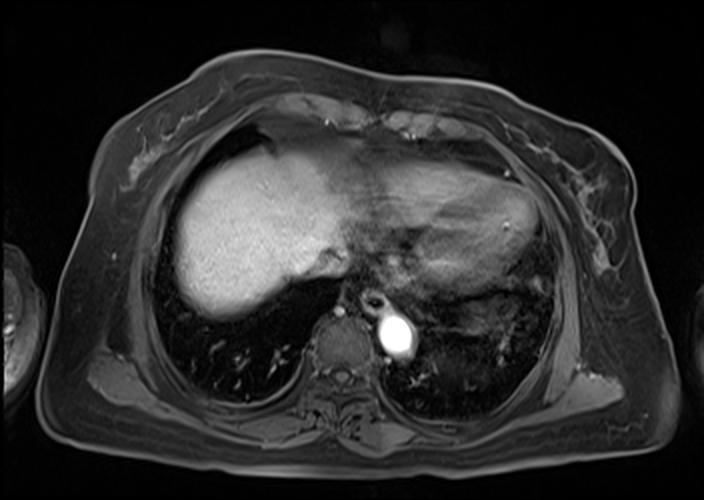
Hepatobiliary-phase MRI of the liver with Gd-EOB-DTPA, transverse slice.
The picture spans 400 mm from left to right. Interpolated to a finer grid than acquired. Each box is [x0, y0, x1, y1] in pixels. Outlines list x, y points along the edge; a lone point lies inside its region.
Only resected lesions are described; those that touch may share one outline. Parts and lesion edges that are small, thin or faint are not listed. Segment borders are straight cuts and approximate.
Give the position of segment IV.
Outline 290,152 313,160 329,186 327,241 321,247 220,169 246,156 275,158.
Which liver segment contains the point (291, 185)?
Segment IV.
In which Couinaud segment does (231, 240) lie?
Segment VIII.
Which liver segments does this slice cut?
Segments II, IV, VII and VIII.